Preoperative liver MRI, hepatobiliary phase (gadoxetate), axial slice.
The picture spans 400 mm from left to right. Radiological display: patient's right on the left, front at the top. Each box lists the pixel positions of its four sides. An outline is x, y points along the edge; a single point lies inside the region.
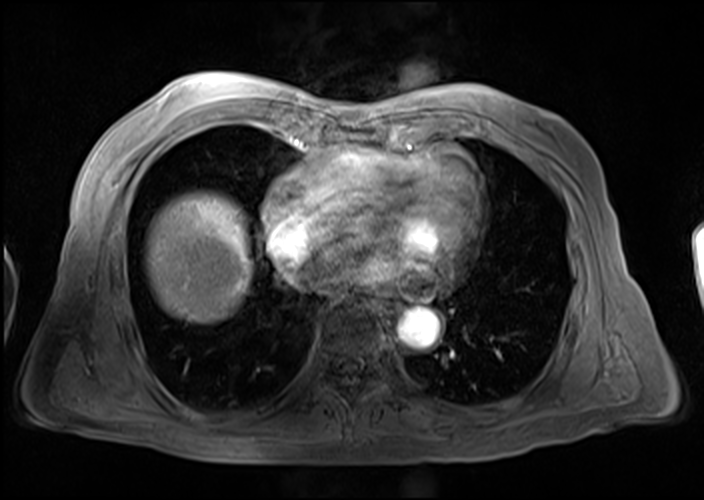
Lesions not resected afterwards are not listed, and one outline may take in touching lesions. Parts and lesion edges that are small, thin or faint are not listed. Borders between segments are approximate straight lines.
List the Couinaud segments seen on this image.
Segments 4, 7 and 8.
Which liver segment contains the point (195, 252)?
Segment 8.
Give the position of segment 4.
Outline (194, 192) (215, 192) (216, 194) (221, 194) (222, 196) (229, 198) (241, 210) (245, 221).
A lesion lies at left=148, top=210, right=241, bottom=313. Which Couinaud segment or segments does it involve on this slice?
Segment 8.
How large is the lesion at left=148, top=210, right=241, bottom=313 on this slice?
About 60 mm.